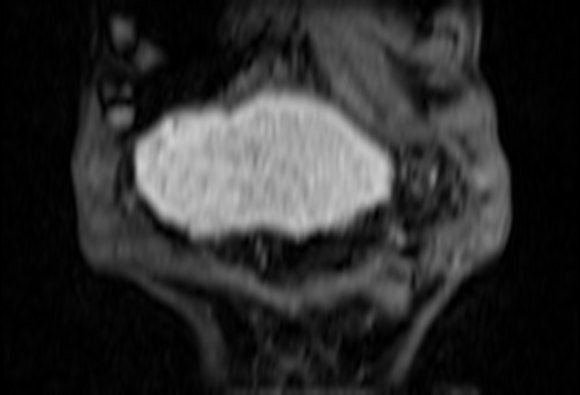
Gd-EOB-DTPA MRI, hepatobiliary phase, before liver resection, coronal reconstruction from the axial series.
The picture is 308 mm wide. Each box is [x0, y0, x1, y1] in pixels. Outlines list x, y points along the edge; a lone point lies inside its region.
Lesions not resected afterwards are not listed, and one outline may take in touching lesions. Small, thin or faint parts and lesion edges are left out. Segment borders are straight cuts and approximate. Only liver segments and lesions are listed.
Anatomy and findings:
- Segment 2: outline 261,92 300,92 303,99 320,99 354,125 367,143 142,143 160,130 165,119 178,119 181,112 238,112
- Segment 3: outline 141,144 374,145 387,166 387,195 338,223 305,229 302,236 268,223 195,236 188,223 161,216 140,189
No resected lesion lies on this slice.